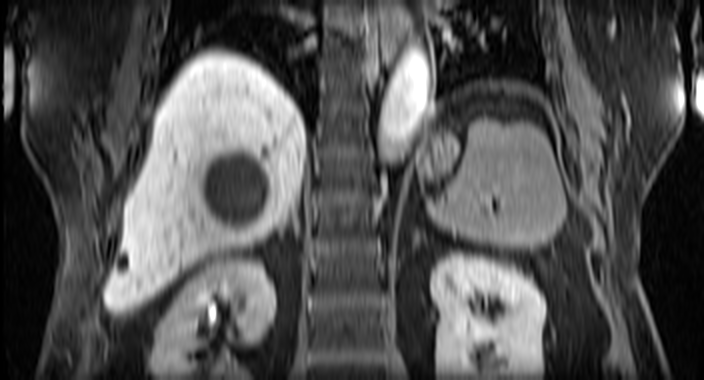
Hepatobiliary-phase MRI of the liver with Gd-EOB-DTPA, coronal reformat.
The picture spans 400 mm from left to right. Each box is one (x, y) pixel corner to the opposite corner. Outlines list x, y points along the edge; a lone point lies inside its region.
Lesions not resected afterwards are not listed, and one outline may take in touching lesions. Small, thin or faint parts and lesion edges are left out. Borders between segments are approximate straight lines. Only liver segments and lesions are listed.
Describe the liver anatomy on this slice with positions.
Couinaud segment VI: outline 135,184 301,188 291,201 293,209 285,212 285,225 277,226 264,242 219,247 185,268 168,289 161,289 130,316 113,316 102,291 112,259 118,257 122,212. Couinaud segment VII is seen at (136, 53) to (307, 184).
No lesion that was later resected is cut by this slice.